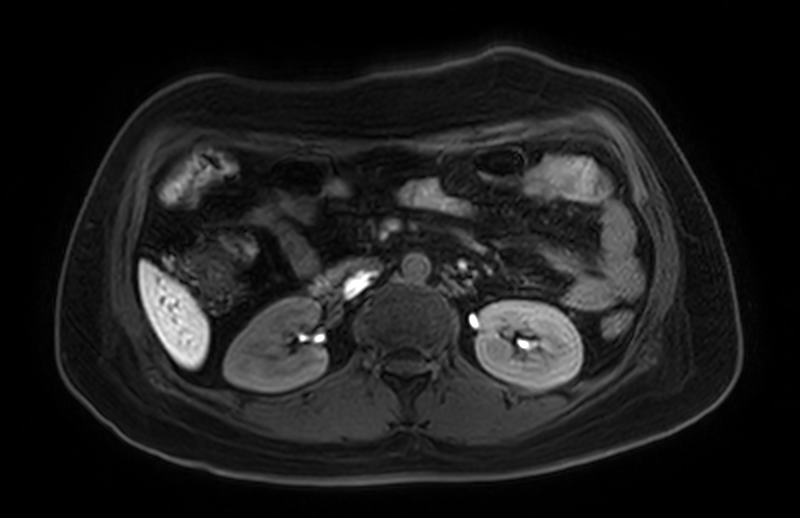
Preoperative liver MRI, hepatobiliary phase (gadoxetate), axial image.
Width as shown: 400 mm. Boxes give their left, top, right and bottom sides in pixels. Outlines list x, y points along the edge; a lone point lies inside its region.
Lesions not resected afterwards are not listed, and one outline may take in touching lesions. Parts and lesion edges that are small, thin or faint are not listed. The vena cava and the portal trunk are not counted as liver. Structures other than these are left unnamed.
{"liver": "left=140, top=262, right=207, bottom=367", "right paraspinal musculature": "left=246, top=378, right=401, bottom=439", "left paraspinal musculature": "left=414, top=380, right=567, bottom=437"}